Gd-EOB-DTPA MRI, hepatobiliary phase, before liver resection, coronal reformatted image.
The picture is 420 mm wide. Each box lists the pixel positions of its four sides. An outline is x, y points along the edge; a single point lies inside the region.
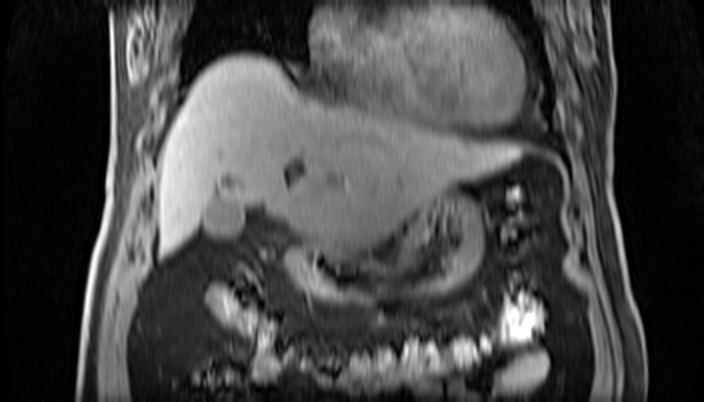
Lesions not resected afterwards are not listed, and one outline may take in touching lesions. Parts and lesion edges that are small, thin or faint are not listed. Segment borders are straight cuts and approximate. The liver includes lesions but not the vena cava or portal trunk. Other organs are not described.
{"liver": "outline (227, 55) (272, 60) (291, 89) (323, 111) (405, 116) (423, 136) (450, 136) (471, 146) (508, 146) (519, 152) (519, 159) (437, 190) (426, 205) (376, 240) (299, 240) (284, 220) (270, 219) (262, 200) (209, 200) (193, 234) (161, 255) (160, 157) (192, 81)"}
No resected lesion lies on this slice.